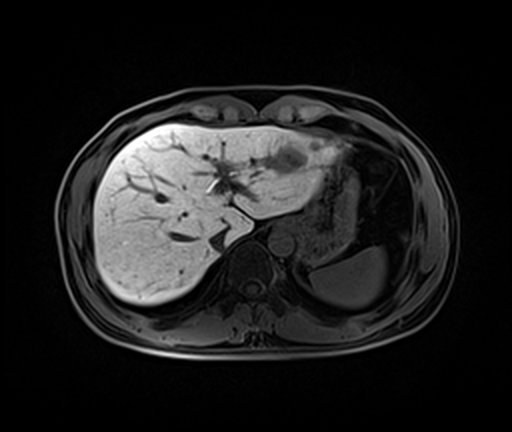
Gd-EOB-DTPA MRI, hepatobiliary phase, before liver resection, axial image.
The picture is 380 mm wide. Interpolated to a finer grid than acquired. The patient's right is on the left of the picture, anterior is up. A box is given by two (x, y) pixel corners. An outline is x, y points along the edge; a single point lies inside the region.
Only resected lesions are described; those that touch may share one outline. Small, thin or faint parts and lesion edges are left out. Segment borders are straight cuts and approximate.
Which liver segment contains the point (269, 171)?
Segment II.
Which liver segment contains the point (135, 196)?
Segment VIII.
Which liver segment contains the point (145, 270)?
Segment VII.
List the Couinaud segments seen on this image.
Segments I, II, IV, VII and VIII.
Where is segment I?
Outline (228, 206) (235, 206) (240, 212) (247, 214) (253, 220) (253, 227) (239, 239) (228, 243) (224, 247) (224, 238) (228, 233) (228, 228) (222, 227) (224, 225) (222, 220) (224, 219) (224, 210).
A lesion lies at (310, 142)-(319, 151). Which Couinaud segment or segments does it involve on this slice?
Segment II.
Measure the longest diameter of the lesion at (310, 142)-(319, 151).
About 8 mm.
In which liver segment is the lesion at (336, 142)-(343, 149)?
Segment II.
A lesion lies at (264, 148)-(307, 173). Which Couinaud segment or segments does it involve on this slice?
Segment II.